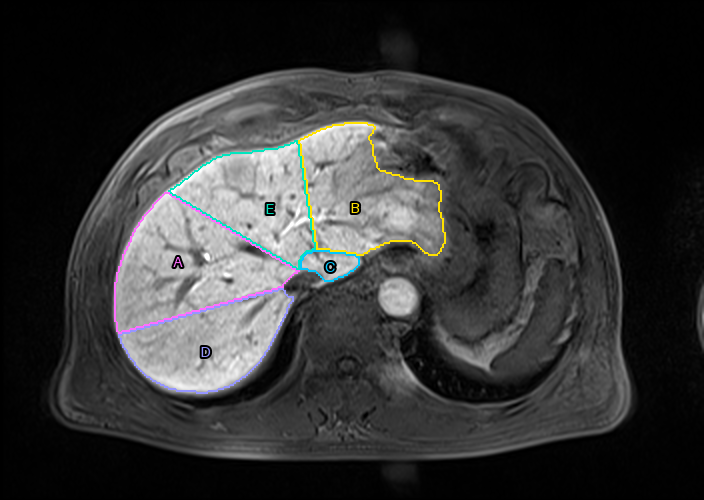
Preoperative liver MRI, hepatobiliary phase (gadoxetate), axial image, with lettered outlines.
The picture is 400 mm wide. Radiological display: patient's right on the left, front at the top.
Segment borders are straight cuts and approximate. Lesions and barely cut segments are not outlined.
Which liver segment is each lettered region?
A: segment VIII
B: segment II
C: segment I
D: segment VII
E: segment IV